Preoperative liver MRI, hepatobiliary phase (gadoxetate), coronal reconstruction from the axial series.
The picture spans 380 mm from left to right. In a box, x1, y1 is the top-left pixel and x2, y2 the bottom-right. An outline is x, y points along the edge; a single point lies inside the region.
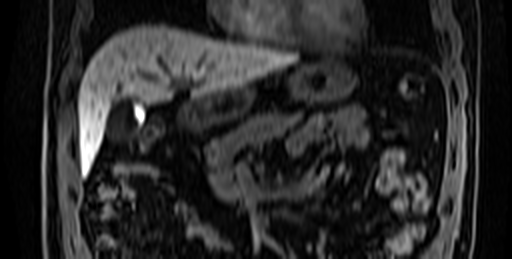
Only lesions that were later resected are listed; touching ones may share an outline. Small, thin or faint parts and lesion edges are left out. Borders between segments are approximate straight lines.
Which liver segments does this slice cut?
Segments II, III, IV, V and VIII.
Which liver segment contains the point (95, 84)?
Segment VIII (right anterior section, superior).
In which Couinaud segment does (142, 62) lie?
Segment IV (left medial section).
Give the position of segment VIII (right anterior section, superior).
Outline 106,41 105,71 113,96 80,96 80,86 86,69 92,57 100,51.
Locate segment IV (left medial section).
Outline 137,24 166,24 168,28 180,28 182,32 196,32 207,41 205,59 199,71 193,80 173,80 170,100 114,96 108,83 108,41 117,32 125,32.